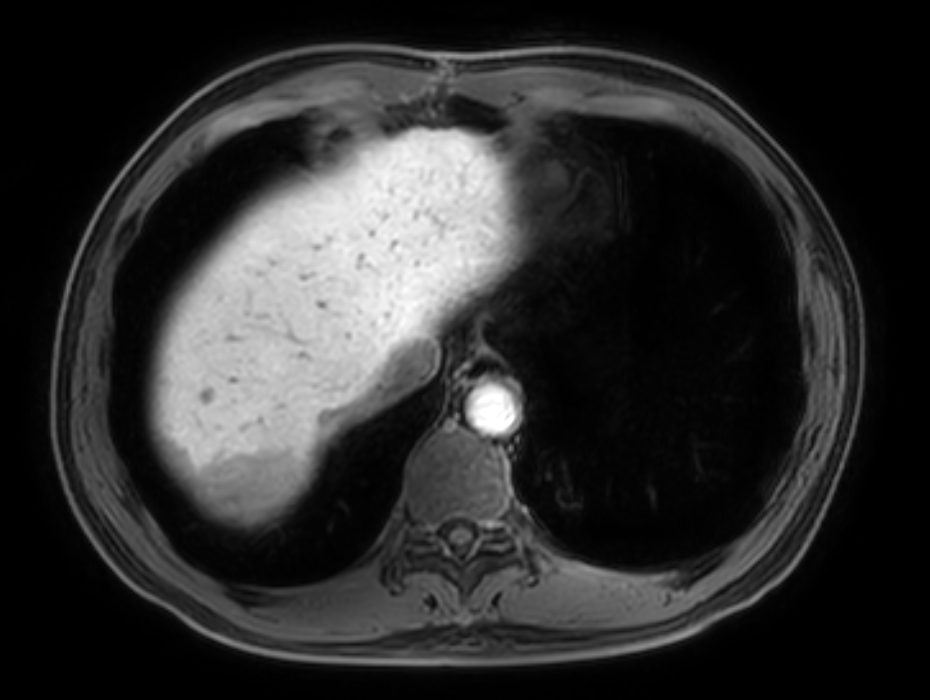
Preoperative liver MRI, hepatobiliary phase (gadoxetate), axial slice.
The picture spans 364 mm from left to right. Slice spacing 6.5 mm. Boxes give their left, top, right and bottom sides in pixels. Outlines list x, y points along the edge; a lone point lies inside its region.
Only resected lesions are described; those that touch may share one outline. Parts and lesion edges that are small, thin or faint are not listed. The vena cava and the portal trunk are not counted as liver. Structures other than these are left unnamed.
The liver is seen at left=158, top=129, right=515, bottom=519. The focal liver lesion occupies left=199, top=389, right=214, bottom=404, 6 mm across on this slice, darker than the surrounding parenchyma.